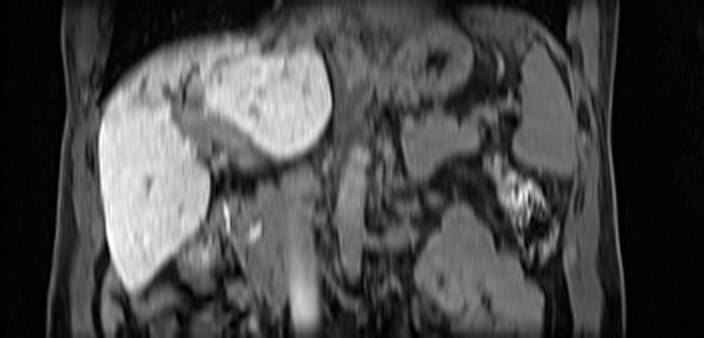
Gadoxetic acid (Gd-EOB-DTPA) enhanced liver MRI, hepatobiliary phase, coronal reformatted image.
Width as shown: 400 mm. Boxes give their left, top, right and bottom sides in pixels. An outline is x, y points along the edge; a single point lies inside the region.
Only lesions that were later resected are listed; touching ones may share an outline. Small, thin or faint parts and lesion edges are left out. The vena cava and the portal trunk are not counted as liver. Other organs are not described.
Liver: left=98, top=37, right=331, bottom=295. The spleen occupies left=514, top=48, right=571, bottom=173.